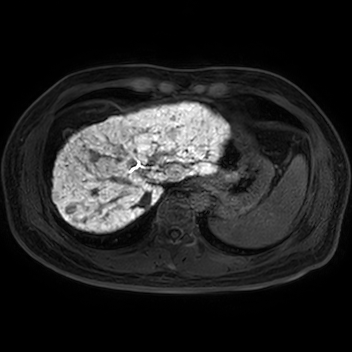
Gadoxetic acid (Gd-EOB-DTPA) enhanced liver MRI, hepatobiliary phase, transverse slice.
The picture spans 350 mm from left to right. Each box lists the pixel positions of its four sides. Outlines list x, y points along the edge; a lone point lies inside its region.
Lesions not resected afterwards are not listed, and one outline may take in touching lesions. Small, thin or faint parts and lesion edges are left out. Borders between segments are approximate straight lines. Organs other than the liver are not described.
Segment I lies at (156, 191). Segment II lies at (185, 139). Segment IV is seen at (105, 145). Segment VII lies at (115, 215). Segment VIII is seen at (79, 187).
No resected lesion lies on this slice.